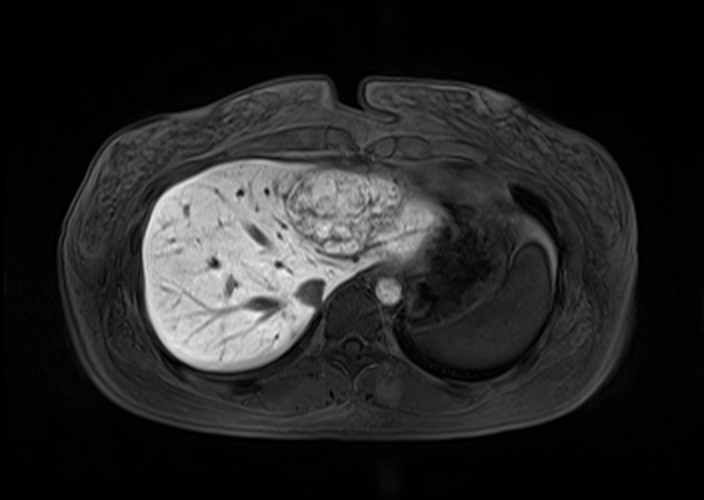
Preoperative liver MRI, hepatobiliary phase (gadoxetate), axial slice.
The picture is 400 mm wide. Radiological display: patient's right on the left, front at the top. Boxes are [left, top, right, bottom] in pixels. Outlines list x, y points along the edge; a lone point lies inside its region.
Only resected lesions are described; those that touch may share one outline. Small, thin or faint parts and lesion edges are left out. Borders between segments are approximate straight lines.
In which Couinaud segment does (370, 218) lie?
Segment II.
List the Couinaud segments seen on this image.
Segments I, II, IV, VII and VIII.
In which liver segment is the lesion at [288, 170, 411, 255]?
Segment II, partly also segment IV.
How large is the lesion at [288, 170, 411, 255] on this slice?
About 71 mm.